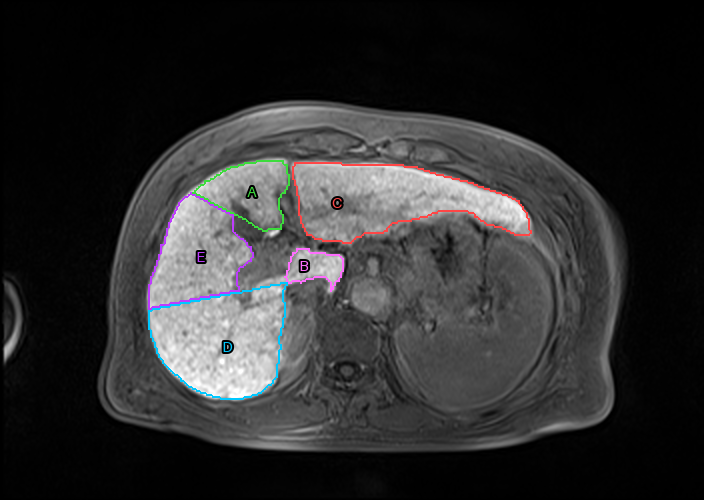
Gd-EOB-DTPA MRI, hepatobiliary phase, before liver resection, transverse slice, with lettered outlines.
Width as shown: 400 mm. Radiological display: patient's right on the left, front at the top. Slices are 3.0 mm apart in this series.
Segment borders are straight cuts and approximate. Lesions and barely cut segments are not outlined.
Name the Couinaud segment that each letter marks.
A: segment IV
B: segment I
C: segment III
D: segment VII
E: segment VIII